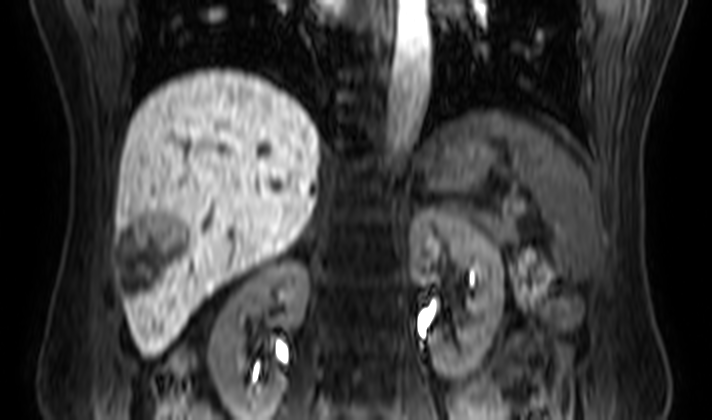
Gd-EOB-DTPA MRI, hepatobiliary phase, before liver resection, coronal reconstruction from the axial series.
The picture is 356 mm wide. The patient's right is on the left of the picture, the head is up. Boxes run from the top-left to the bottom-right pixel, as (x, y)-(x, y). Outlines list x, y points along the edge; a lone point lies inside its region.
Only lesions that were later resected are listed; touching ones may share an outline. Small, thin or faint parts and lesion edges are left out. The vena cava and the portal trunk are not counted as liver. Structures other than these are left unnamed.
{"liver": "outline (215, 68) (256, 76) (284, 92) (305, 113) (317, 137) (317, 170) (311, 181) (313, 206) (284, 251) (219, 283) (191, 309) (177, 334) (160, 351) (145, 355) (130, 326) (124, 293) (116, 282) (114, 245) (122, 157) (130, 125) (153, 92) (183, 76) (212, 72)", "spleen": "outline (471, 116) (524, 116) (583, 169) (597, 213) (597, 262) (582, 275) (556, 258) (556, 229) (520, 170) (514, 149) (484, 127) (455, 135) (452, 127) (444, 126) (468, 124)", "liver lesion": "outline (147, 208) (180, 212) (189, 229) (189, 250) (165, 269) (158, 283) (151, 285) (150, 295) (127, 299) (114, 253) (122, 229) (137, 212); measuring 51 mm on this slice; hypointense to the surrounding liver"}